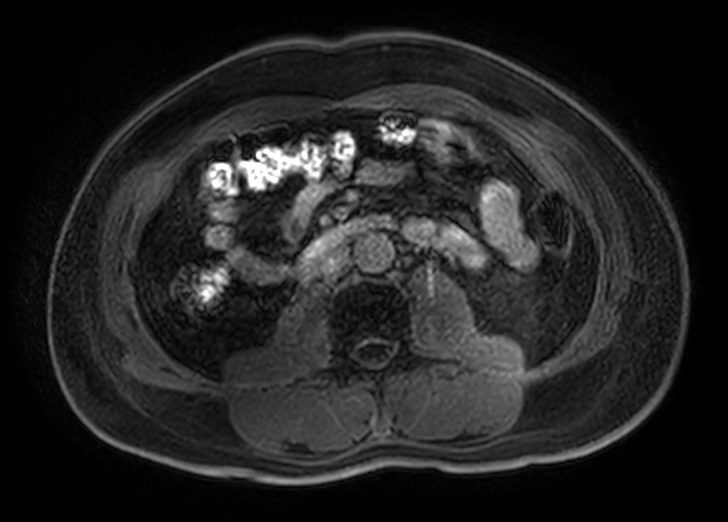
Preoperative liver MRI, hepatobiliary phase (gadoxetate), axial image.
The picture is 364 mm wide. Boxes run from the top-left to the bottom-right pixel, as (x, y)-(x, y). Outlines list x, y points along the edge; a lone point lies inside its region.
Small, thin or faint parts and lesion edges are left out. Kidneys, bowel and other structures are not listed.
The right paraspinal musculature is seen at (230, 388)-(375, 453). The left paraspinal musculature lies at (384, 368)-(521, 439).